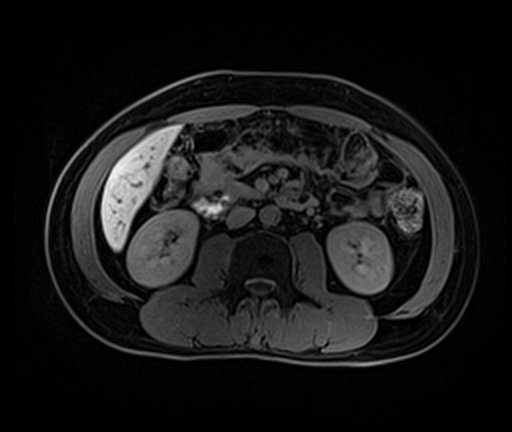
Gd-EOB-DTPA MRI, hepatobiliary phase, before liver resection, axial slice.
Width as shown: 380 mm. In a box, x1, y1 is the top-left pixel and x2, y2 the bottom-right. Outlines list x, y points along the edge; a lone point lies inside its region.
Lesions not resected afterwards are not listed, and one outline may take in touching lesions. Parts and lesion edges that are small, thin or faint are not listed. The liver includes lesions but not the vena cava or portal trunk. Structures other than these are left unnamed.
{"liver": "outline 170,126 177,126 179,129 161,160 157,177 133,212 123,245 119,249 114,249 108,243 102,225 102,200 106,182 122,156 154,132", "right paraspinal muscle group (erector spinae)": "x1=140 y1=304 x2=249 y2=345", "left paraspinal muscle group (erector spinae)": "x1=262 y1=302 x2=375 y2=351"}